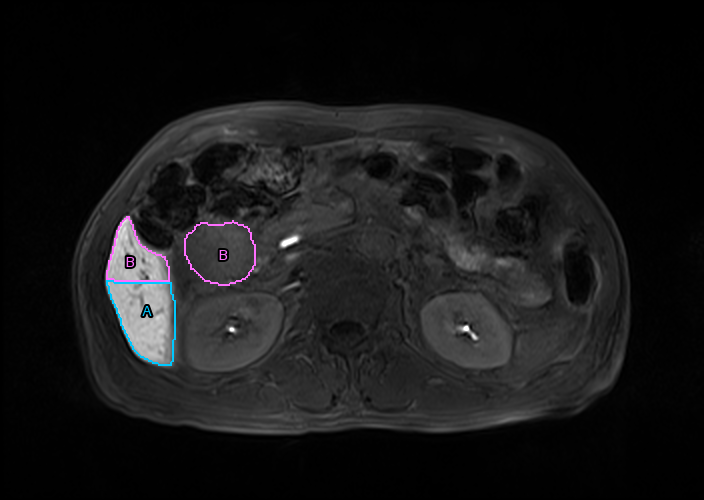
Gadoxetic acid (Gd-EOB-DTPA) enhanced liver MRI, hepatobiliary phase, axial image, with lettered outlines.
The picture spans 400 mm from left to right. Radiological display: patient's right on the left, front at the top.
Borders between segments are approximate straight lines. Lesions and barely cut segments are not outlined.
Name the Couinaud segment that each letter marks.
A: Couinaud segment VI
B: Couinaud segment V